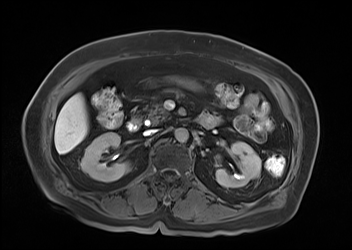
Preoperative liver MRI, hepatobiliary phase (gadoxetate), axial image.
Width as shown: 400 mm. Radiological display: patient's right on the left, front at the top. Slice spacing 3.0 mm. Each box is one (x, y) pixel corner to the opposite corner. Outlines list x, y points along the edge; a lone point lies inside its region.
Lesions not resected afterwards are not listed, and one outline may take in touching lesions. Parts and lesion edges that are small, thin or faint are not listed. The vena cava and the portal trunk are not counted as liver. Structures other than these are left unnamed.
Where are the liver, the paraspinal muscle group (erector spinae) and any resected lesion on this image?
The liver occupies outline 80,91 82,92 87,107 88,131 69,151 59,153 54,140 56,121 66,102. The right paraspinal muscle group (erector spinae) is seen at outline 138,185 143,185 151,195 153,194 153,187 157,190 163,189 161,199 156,201 152,210 141,214 134,212 127,216 119,216 102,207 100,203 103,198 119,196 125,199 126,192. The left paraspinal muscle group (erector spinae) lies at outline 174,189 181,190 181,199 184,199 191,189 196,190 210,204 227,206 235,209 236,212 212,222 195,222 193,219 183,219 175,215 173,211 175,203 171,197 171,192.